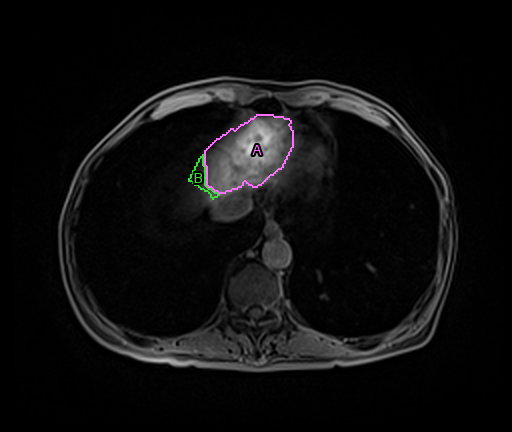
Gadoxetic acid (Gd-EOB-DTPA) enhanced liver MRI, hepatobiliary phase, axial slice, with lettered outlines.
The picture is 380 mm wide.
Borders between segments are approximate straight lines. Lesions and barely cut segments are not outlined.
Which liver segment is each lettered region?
A: segment 2
B: segment 4